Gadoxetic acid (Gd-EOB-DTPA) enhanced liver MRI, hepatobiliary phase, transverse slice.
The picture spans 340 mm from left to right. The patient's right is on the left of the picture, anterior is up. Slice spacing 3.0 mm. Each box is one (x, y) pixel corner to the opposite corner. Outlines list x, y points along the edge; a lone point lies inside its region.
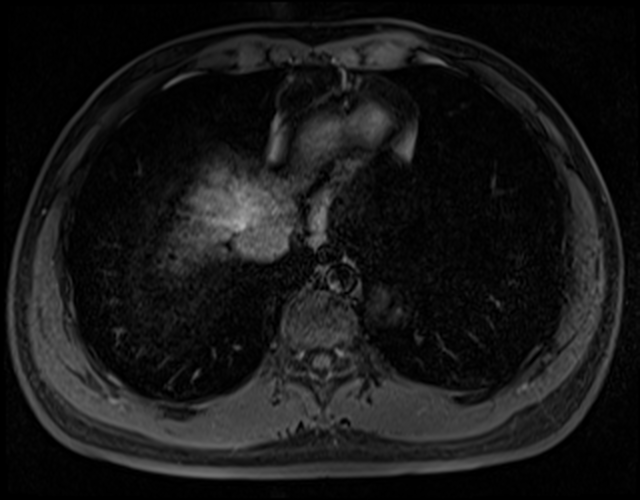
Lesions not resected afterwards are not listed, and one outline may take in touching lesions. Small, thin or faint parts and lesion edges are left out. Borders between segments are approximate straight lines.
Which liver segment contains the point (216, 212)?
Couinaud segment VIII.
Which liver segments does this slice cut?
Couinaud segments IV, VII and VIII.
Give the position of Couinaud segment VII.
Outline 182,246 211,246 211,249 209,250 209,253 206,253 189,263 180,265 178,263 178,250.
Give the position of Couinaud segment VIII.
Outline 208,176 217,176 227,184 257,214 257,219 221,241 182,245 188,206.